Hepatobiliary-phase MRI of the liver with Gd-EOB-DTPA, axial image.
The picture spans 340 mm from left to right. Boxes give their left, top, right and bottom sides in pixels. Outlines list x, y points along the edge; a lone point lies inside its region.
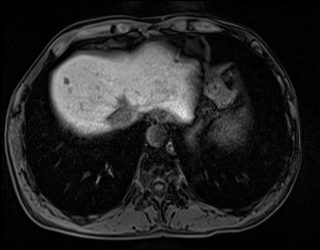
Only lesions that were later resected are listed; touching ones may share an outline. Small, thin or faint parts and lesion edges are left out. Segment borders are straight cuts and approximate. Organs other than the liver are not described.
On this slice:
- Segment II (left lateral section, superior): left=116, top=44, right=198, bottom=121
- Segment IV (left medial section): outline (78, 55) (115, 58) (124, 99) (119, 105) (113, 108) (57, 69) (67, 60)
- Segment VII (right posterior section, superior): outline (102, 120) (105, 120) (106, 123) (108, 125) (108, 127) (97, 132) (82, 132) (75, 129) (70, 124) (75, 123) (82, 123) (83, 122) (90, 122) (91, 121) (101, 121)
- Segment VIII (right anterior section, superior): outline (56, 70) (114, 109) (105, 119) (101, 120) (74, 123) (65, 121) (59, 115) (51, 94) (52, 77)
No lesion that was later resected is cut by this slice.